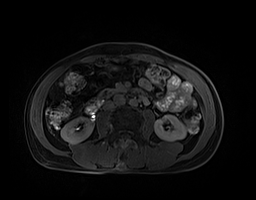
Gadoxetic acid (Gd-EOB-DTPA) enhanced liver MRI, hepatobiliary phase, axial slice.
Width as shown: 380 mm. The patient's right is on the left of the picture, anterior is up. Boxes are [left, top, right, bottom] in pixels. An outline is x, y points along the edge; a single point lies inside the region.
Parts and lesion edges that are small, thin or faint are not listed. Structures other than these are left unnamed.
{"right back muscle group (paraspinal)": "outline 98,142 106,142 110,148 115,146 119,147 120,158 114,166 104,166 99,163 98,167 96,168 87,168 76,163 73,158 73,154 75,154 76,151 86,150 93,147", "left back muscle group (paraspinal)": "outline 149,145 174,152 176,160 163,168 152,168 147,166 128,166 127,158 130,148 143,147"}